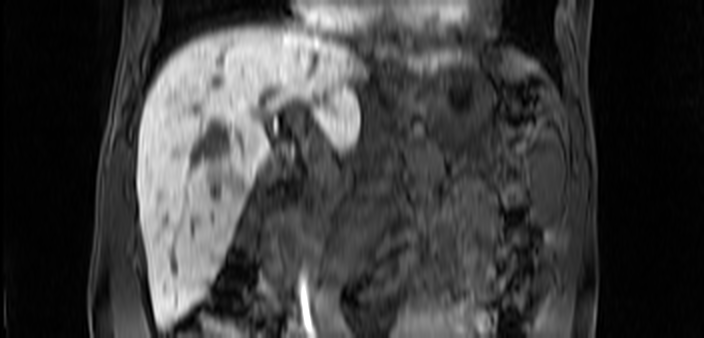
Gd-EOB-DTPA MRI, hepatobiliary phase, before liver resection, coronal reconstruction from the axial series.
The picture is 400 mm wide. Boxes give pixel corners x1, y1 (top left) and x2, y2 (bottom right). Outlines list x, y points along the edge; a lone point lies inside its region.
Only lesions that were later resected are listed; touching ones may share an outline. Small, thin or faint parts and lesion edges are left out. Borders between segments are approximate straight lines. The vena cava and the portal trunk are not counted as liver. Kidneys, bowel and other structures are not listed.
The liver lies at outline 227,21 292,21 303,32 349,48 359,64 355,83 349,85 359,107 357,141 337,152 314,120 310,99 267,110 269,162 247,191 221,267 203,299 159,332 138,209 140,112 174,48 195,32. The spleen lies at x1=534 y1=137 x2=561 y2=216. The hepatic lesion lies at x1=198 y1=116 x2=229 y2=157, in segment V, longest diameter 26 mm here, hypointense relative to the liver.